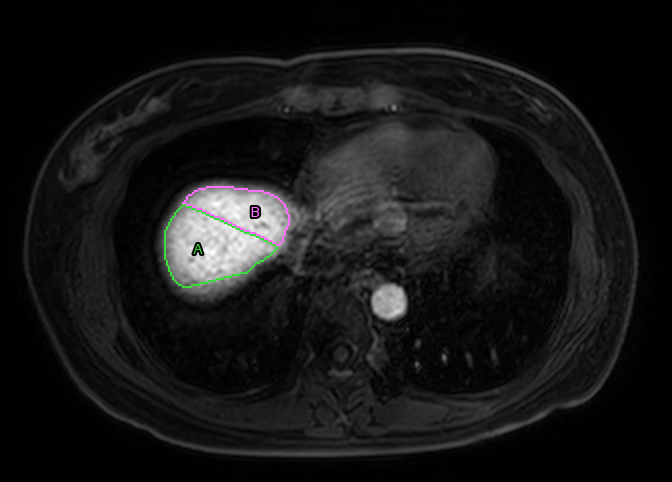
Preoperative liver MRI, hepatobiliary phase (gadoxetate), axial image, with regions outlined and lettered.
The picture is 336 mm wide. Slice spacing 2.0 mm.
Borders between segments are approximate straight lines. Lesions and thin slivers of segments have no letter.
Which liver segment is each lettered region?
A: Couinaud segment VIII
B: Couinaud segment IV